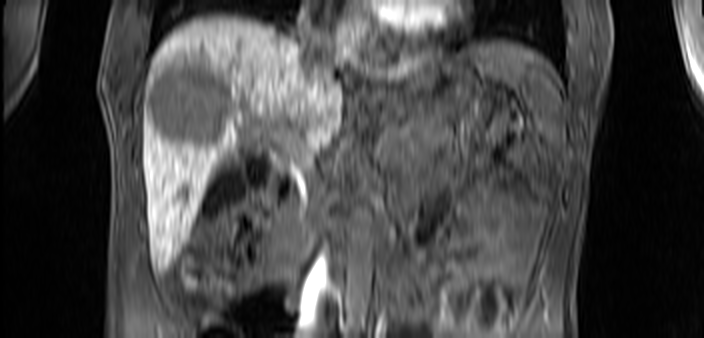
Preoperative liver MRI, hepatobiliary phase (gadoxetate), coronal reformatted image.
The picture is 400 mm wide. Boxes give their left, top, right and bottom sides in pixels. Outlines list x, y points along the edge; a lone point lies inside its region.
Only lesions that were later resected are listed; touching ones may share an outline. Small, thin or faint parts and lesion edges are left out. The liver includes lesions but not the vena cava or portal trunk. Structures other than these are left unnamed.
The liver lies at outline (216, 11) (262, 21) (277, 37) (294, 42) (308, 89) (323, 74) (341, 85) (341, 120) (318, 152) (310, 151) (312, 143) (304, 141) (306, 133) (294, 115) (263, 120) (239, 136) (229, 157) (211, 170) (183, 246) (165, 273) (155, 274) (144, 172) (150, 70) (171, 32). Spleen: outline (533, 69) (537, 74) (544, 74) (550, 79) (557, 91) (559, 109) (554, 115) (539, 115) (532, 104) (528, 75). The lesion is seen at outline (178, 48) (206, 53) (231, 80) (233, 104) (223, 117) (227, 125) (223, 135) (208, 147) (161, 142) (160, 133) (154, 130) (154, 117) (146, 109) (156, 70) (176, 58), 59 mm across on this slice, hypointense to the surrounding liver.